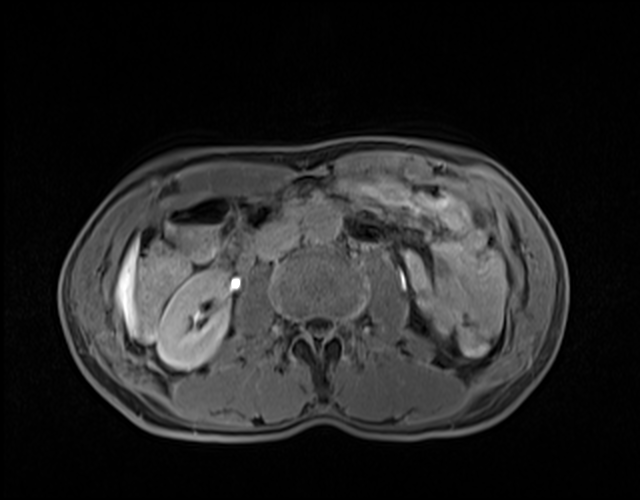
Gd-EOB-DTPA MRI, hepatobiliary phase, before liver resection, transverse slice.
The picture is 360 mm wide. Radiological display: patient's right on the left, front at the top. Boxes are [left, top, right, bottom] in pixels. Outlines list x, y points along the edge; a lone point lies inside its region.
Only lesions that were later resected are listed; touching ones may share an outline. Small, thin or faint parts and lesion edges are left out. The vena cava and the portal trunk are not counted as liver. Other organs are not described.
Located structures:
- Liver: outline 138,238 137,315 139,316 139,337 136,337 128,331 128,328 126,327 126,324 124,323 124,320 116,307 116,302 114,301 114,290 116,289 118,274 124,265 126,254 128,253 132,242
- Right paraspinal muscle group (erector spinae): outline 274,356 280,374 288,369 293,358 311,378 313,397 293,417 264,421 261,417 246,419 237,411 220,411 204,417 182,409 172,395 174,386 180,382 219,376 226,370
- Left paraspinal muscle group (erector spinae): outline 368,354 397,354 457,376 463,384 463,399 451,411 433,417 362,417 348,413 334,399 334,372 344,356 361,368 362,360
This slice passes through no resected lesion.